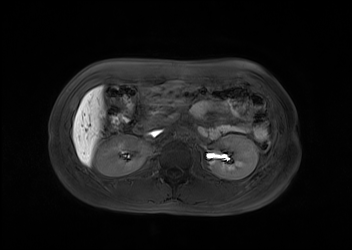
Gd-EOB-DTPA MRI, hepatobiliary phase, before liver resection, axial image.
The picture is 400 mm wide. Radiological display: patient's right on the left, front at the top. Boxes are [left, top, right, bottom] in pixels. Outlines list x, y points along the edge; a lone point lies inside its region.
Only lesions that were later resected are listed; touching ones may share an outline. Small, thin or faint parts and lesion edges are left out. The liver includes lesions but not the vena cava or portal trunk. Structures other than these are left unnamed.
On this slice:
- Liver: outline 98,86 103,87 103,109 95,142 97,145 91,158 91,164 90,166 87,166 80,161 73,142 73,122 82,99 90,90
- Right back muscle group (paraspinal): (139, 190)
- Left back muscle group (paraspinal): (200, 191)
This slice passes through no resected lesion.